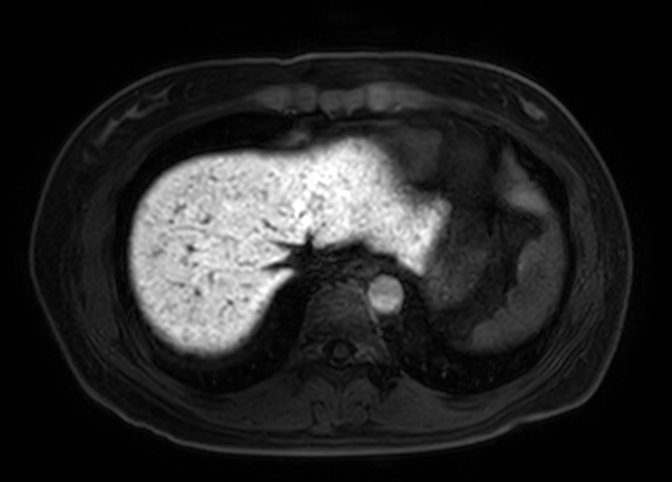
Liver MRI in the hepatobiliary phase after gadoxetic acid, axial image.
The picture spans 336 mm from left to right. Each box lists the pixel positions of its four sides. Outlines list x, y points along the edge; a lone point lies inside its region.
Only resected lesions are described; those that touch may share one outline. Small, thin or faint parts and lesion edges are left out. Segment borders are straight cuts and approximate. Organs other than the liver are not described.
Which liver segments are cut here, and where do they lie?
Segment II lies at outline (346, 140) (373, 144) (385, 156) (408, 196) (437, 196) (447, 204) (447, 217) (421, 273) (410, 269) (395, 253) (382, 251) (363, 237) (323, 245) (308, 237) (292, 156) (325, 150). Segment IV: outline (244, 152) (291, 158) (307, 234) (303, 241) (282, 247) (152, 189) (164, 174) (186, 162). Segment VII is seen at outline (266, 268) (285, 272) (283, 281) (273, 288) (251, 329) (235, 345) (221, 351) (202, 353) (176, 345) (154, 325) (144, 307) (152, 300). Segment VIII occupies outline (150, 190) (261, 236) (281, 246) (285, 255) (271, 267) (142, 303) (132, 277) (130, 252) (136, 214).